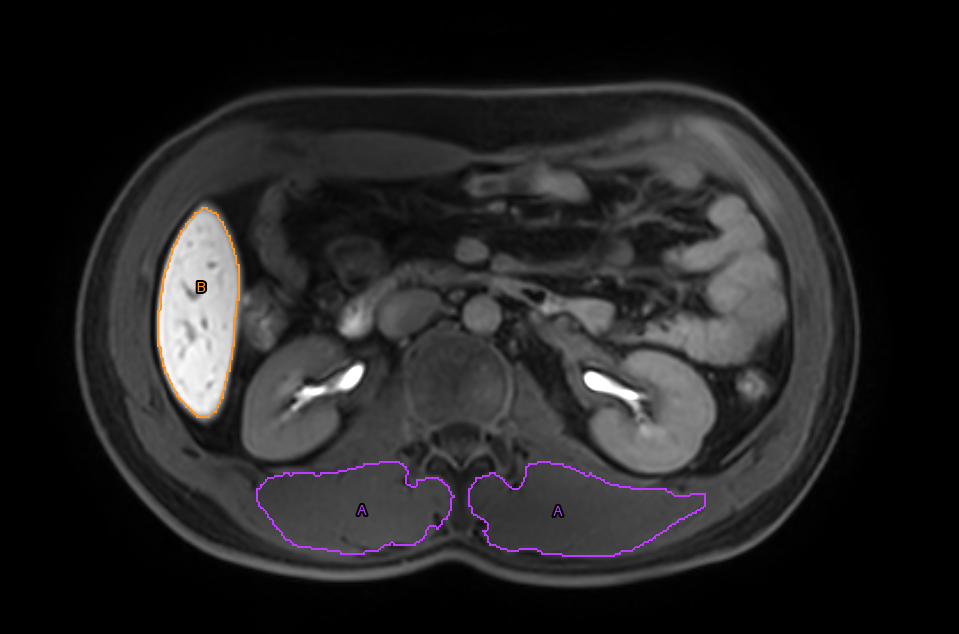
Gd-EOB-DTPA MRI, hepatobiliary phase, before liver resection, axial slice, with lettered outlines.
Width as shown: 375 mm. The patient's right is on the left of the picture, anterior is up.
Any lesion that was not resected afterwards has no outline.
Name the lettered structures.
A: paraspinal muscle group (erector spinae)
B: liver